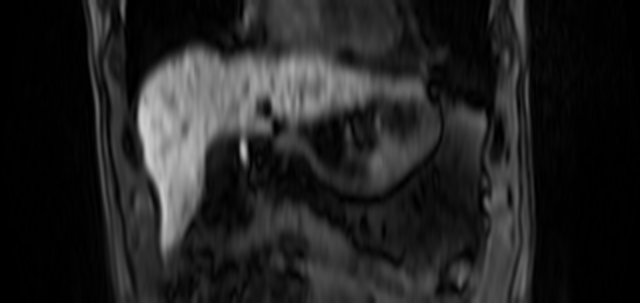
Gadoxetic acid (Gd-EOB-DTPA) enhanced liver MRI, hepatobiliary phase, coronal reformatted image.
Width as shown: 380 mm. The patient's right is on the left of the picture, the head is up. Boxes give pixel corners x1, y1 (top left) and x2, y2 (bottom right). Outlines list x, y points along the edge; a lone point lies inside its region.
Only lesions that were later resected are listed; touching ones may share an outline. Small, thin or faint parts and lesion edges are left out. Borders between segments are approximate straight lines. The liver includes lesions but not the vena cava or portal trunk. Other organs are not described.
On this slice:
- Liver: outline 193,45 227,61 331,56 341,66 357,66 373,76 418,81 421,89 416,95 359,100 312,120 283,120 270,100 259,100 255,109 269,129 221,130 209,137 197,200 181,236 162,246 162,203 146,165 138,107 142,87 156,66